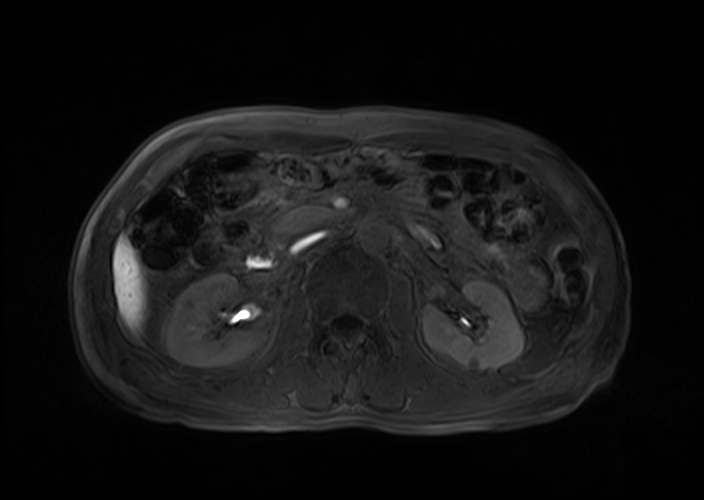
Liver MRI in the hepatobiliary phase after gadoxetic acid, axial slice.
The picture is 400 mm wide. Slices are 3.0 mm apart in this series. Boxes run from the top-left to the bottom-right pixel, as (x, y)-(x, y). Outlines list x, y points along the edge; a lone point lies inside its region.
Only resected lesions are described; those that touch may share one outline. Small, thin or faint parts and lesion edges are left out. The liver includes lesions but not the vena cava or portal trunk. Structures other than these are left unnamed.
Liver: (114, 236)-(145, 327). The right paraspinal muscle group (erector spinae) lies at (312, 385). The left paraspinal muscle group (erector spinae) lies at (404, 379).
No resected lesion lies on this slice.